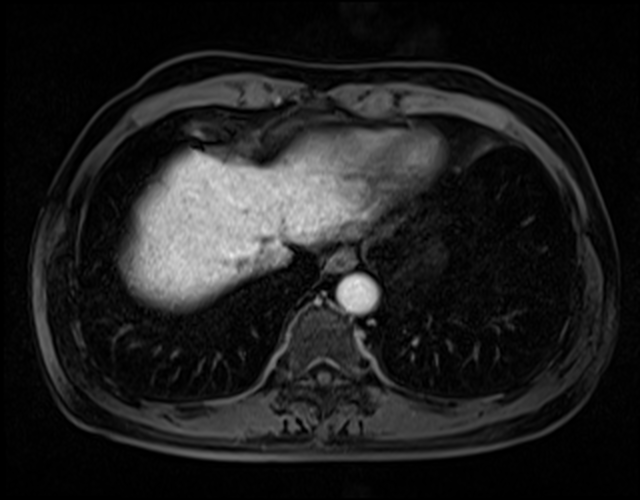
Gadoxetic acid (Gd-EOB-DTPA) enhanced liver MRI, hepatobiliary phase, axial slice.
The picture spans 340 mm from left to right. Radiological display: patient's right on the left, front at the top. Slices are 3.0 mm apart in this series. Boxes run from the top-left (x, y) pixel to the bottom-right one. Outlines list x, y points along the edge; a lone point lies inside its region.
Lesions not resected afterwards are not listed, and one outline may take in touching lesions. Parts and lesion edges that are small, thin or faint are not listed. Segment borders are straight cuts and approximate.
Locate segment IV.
Outline 192,152 226,164 239,162 254,168 277,168 281,202 279,243 256,243 164,183 168,170.
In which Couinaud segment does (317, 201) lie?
Segment II.
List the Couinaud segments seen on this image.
Segments II, IV, VII and VIII.
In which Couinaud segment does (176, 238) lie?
Segment VIII.
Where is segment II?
Outline 308,144 323,144 339,164 341,175 359,186 363,215 349,227 313,241 282,241 278,166.